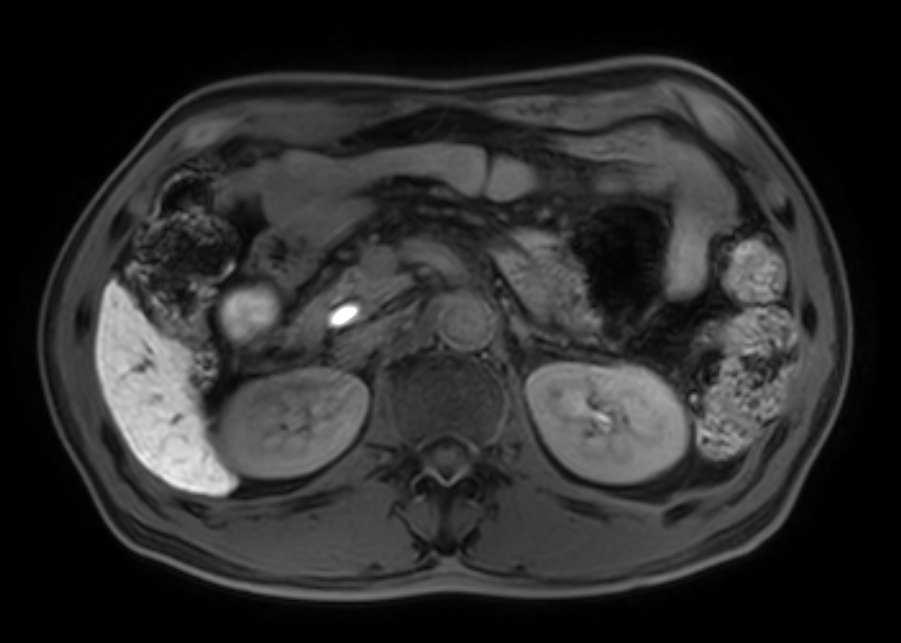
Liver MRI in the hepatobiliary phase after gadoxetic acid, transverse slice.
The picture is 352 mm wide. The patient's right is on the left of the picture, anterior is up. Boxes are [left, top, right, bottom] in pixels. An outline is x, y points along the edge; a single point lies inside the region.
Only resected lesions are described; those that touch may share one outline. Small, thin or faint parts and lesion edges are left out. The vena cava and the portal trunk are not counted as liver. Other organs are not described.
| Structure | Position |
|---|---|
| liver | outline 113,283 154,331 182,352 187,394 206,441 232,481 225,492 209,494 169,483 136,456 124,437 107,401 95,356 102,301 |
| back muscle group (paraspinal) | [223, 487, 418, 568] and [405, 501, 440, 540] and [453, 486, 673, 570] |
This slice passes through no resected lesion.